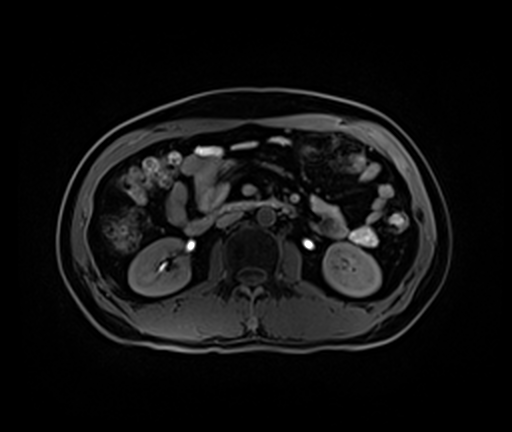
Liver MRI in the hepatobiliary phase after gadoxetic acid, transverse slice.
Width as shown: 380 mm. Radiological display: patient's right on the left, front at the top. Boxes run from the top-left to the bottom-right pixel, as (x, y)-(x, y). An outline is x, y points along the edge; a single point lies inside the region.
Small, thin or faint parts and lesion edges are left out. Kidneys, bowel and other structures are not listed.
The right paraspinal muscle group (erector spinae) occupies (138, 294)-(249, 335). The left paraspinal muscle group (erector spinae) lies at (254, 298)-(365, 339).